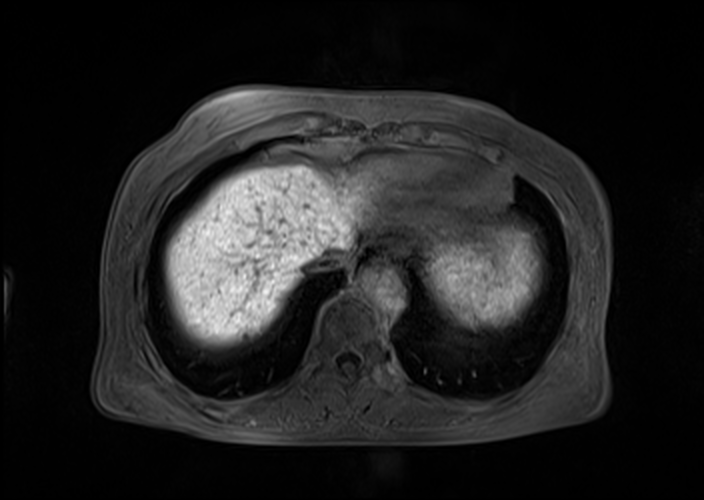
Preoperative liver MRI, hepatobiliary phase (gadoxetate), axial image.
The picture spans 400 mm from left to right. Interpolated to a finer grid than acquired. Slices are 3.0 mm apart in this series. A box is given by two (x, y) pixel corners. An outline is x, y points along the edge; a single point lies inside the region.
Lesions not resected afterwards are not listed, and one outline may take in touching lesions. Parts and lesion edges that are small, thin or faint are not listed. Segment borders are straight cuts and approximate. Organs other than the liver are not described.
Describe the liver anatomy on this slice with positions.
Segment 2 occupies outline (354, 176) (371, 178) (375, 184) (375, 195) (371, 202) (371, 209) (355, 226) (349, 243) (343, 247) (338, 247) (334, 245) (338, 194) (342, 182) (346, 178) (353, 178) and outline (502, 228) (519, 228) (535, 236) (541, 268) (539, 279) (525, 305) (509, 321) (499, 325) (460, 325) (436, 307) (432, 260) (442, 246) (495, 240). Segment 4 is seen at outline (276, 166) (305, 166) (341, 182) (335, 206) (333, 245) (320, 249) (236, 177) (248, 170). Segment 7 is seen at outline (282, 268) (299, 268) (295, 283) (283, 294) (273, 317) (257, 331) (239, 339) (225, 343) (204, 341) (190, 333) (176, 313) (168, 276). Segment 8 lies at outline (234, 176) (321, 251) (301, 267) (168, 275) (168, 248) (174, 236) (208, 196) (224, 180).
This slice passes through no resected lesion.